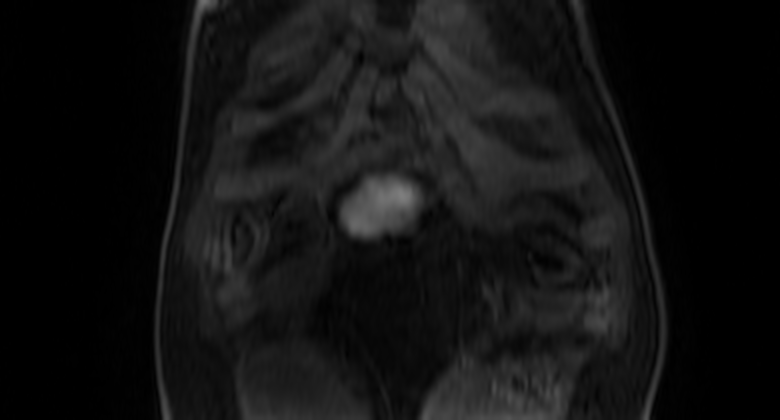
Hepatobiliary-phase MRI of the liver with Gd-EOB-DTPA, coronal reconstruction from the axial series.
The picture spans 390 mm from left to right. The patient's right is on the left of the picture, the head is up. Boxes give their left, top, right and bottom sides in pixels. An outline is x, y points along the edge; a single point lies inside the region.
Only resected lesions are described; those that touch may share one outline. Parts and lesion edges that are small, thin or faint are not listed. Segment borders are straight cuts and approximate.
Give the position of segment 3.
(363, 219).
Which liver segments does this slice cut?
Segment 3.